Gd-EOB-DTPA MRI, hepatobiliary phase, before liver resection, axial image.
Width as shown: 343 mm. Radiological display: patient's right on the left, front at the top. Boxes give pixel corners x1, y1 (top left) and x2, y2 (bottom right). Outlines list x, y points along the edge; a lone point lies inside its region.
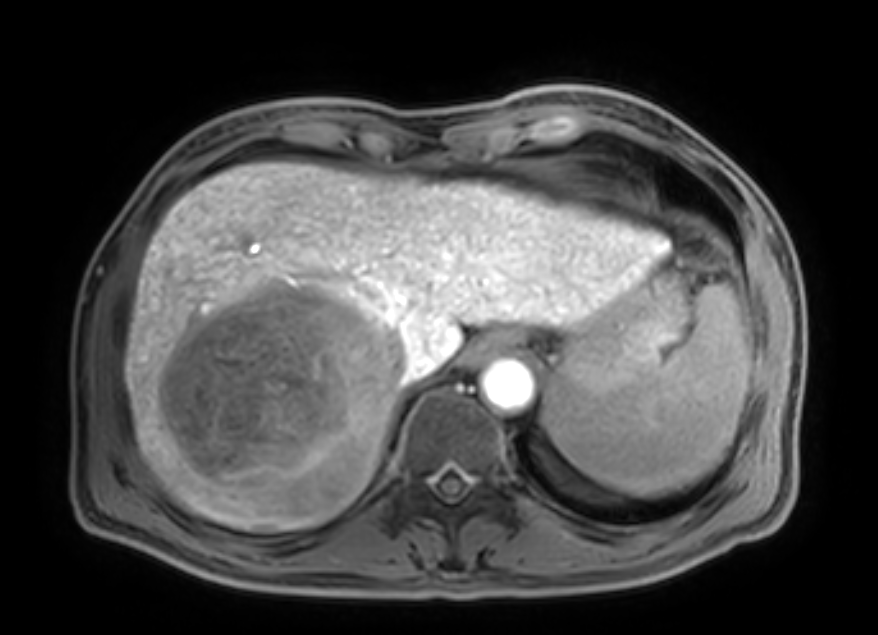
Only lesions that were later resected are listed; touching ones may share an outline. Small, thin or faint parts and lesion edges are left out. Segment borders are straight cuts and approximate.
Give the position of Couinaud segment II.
Outline 377,179 406,184 475,180 531,196 555,194 637,216 651,230 667,232 676,247 603,304 552,328 510,318 455,323 450,314 418,304 401,315.
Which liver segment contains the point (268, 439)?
Couinaud segment VII.
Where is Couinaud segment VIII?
Outline 213,176 392,317 392,325 385,327 391,330 399,356 127,337 138,268 157,219 188,186.
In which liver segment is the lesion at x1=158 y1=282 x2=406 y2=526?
Couinaud segment VII with extension into Couinaud segment VIII.
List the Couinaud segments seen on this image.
Couinaud segments I, II, IV, VII and VIII.
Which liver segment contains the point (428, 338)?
Couinaud segment I.